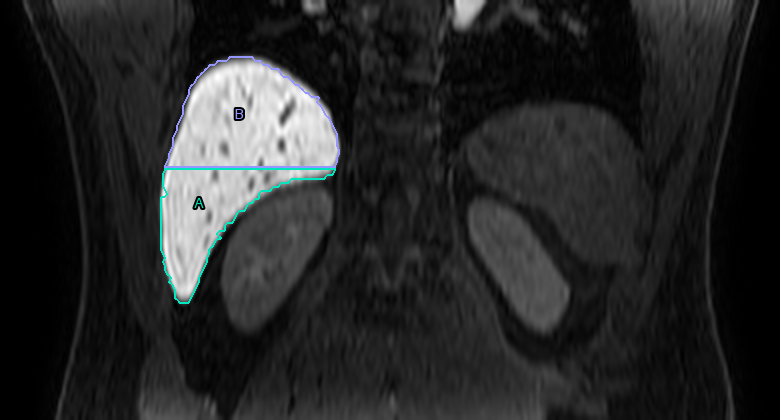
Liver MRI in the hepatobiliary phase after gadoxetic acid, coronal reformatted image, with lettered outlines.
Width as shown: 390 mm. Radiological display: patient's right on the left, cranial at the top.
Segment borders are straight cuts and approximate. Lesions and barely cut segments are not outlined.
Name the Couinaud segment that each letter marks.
A: S6
B: S7